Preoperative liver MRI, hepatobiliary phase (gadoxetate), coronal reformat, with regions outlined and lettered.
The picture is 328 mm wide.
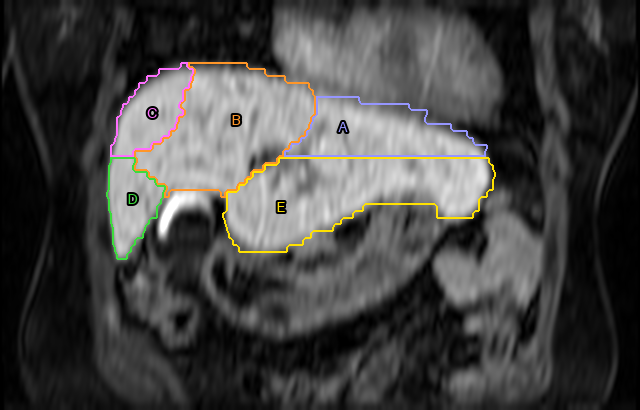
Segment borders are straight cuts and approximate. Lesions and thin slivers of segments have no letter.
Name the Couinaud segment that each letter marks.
A: segment II (left lateral section, superior)
B: segment IV (left medial section)
C: segment VIII (right anterior section, superior)
D: segment V (right anterior section, inferior)
E: segment III (left lateral section, inferior)